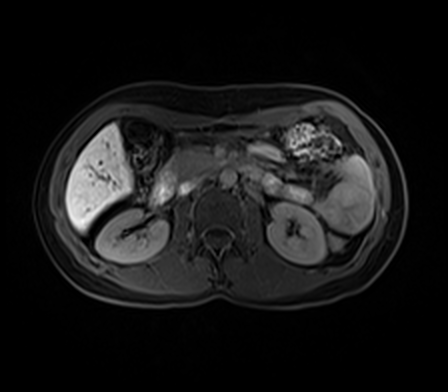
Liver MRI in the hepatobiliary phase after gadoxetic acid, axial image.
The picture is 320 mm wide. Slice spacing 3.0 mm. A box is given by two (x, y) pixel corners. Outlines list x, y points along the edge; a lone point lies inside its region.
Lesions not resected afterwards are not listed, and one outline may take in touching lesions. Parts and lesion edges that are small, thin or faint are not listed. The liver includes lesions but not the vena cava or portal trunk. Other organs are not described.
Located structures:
- Liver: (66, 124)-(129, 229)
- Right back muscle group (paraspinal): (114, 254)-(211, 295)
- Left back muscle group (paraspinal): (224, 252)-(325, 297)